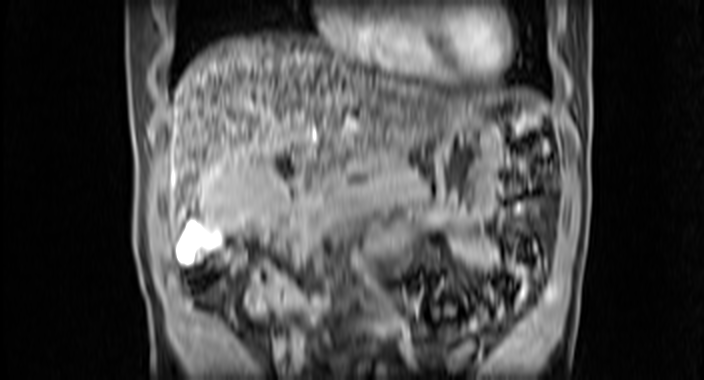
Preoperative liver MRI, hepatobiliary phase (gadoxetate), coronal reconstruction from the axial series.
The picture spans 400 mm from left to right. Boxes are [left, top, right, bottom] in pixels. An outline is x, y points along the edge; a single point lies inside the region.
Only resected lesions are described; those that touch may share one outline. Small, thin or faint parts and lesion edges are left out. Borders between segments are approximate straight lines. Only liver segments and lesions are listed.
Findings:
- S2: outline 324,53 340,53 343,63 367,69 369,79 418,79 421,90 488,90 489,104 470,105 468,115 441,115 438,126 313,126 313,116 324,116 326,106 336,104 338,80
- S3: [298, 126, 433, 173]
- S4: [170, 42, 337, 231]
- Liver lesion: [200, 153, 289, 231]; lying in S4; longest diameter 55 mm here